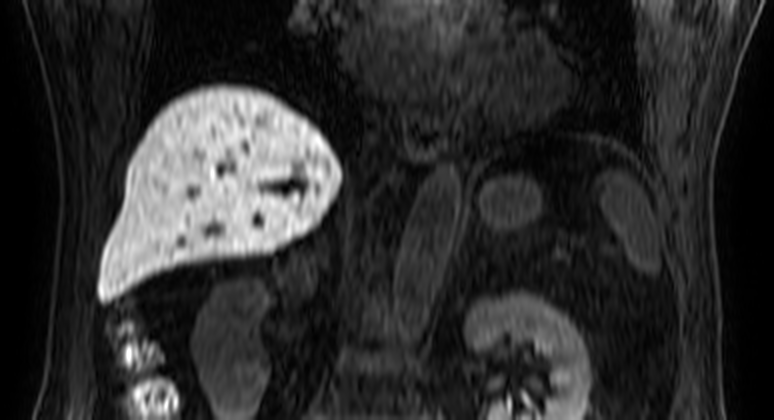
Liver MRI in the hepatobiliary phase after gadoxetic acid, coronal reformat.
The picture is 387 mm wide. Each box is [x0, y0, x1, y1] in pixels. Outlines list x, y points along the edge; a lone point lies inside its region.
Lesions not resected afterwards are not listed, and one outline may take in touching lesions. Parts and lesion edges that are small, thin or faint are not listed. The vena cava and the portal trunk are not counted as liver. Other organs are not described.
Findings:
- Liver: [98, 84, 339, 299]
- Spleen: [600, 168, 659, 274]